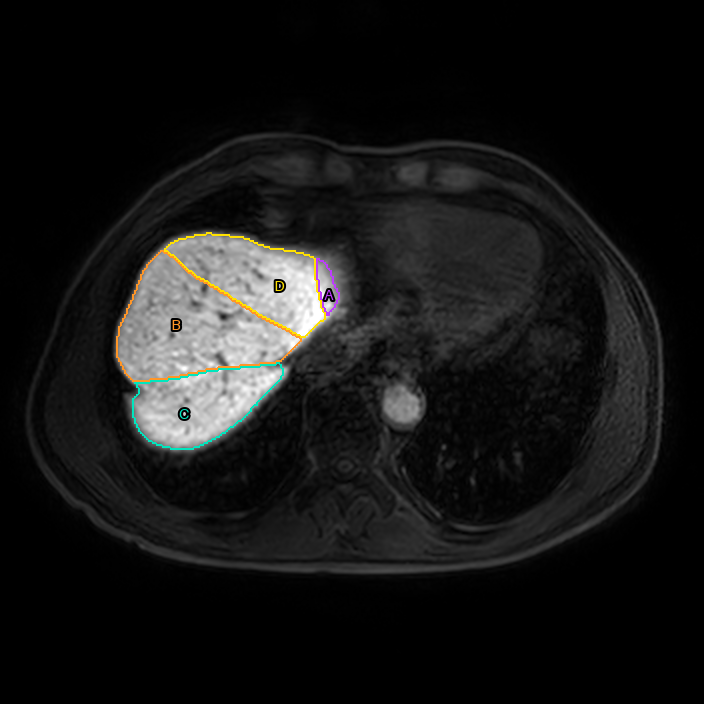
Gadoxetic acid (Gd-EOB-DTPA) enhanced liver MRI, hepatobiliary phase, transverse slice, with regions outlined and lettered.
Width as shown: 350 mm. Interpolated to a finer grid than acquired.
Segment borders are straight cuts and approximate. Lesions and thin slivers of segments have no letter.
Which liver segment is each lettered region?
A: segment II
B: segment VIII
C: segment VII
D: segment IV